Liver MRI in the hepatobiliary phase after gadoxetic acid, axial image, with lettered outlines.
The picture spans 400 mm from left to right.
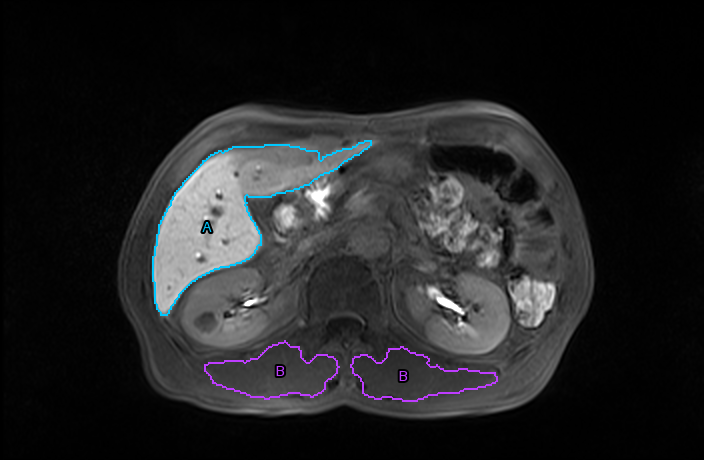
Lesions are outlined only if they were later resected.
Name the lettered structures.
A: liver
B: paraspinal musculature